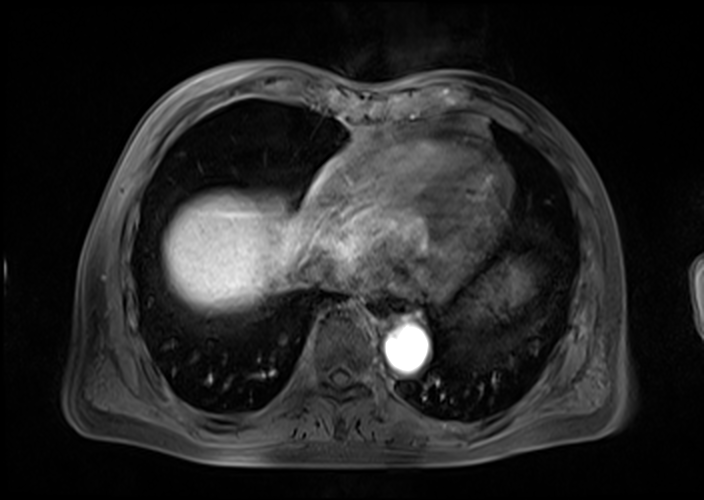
Gd-EOB-DTPA MRI, hepatobiliary phase, before liver resection, axial slice.
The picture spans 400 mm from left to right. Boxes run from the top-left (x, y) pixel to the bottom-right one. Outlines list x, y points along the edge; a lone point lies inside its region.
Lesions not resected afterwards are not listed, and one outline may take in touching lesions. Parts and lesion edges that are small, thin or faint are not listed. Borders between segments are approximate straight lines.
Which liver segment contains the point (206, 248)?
Segment VIII.
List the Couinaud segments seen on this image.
Segments IV, VII and VIII.
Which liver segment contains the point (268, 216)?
Segment IV.